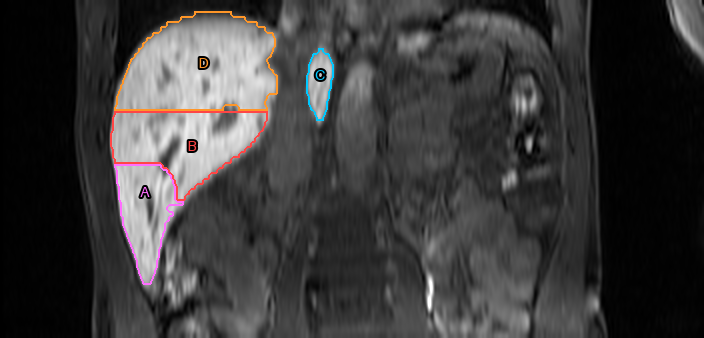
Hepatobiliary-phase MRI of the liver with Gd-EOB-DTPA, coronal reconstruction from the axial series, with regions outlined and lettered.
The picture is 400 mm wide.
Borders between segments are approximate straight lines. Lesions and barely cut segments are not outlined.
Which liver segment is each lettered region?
A: S6
B: S5
C: S1
D: S8